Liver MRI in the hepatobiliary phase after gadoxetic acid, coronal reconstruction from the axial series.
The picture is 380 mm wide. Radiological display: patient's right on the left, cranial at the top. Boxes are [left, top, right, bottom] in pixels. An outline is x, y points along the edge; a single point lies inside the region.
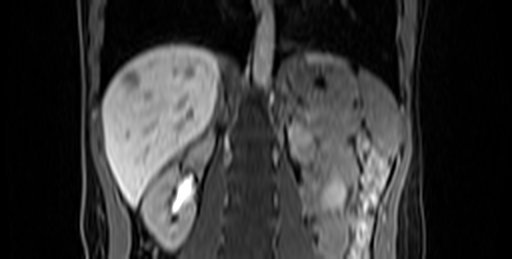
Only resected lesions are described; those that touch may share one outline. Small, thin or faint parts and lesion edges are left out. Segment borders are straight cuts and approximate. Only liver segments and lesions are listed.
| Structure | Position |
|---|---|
| segment II | (315, 58) |
| segment VI | [102, 105, 213, 205] |
| segment VII | [104, 45, 217, 104] |
| focal liver lesion | [120, 69, 139, 92]; located in segment VII; measuring 18 mm on this slice; hypointense to the surrounding liver |